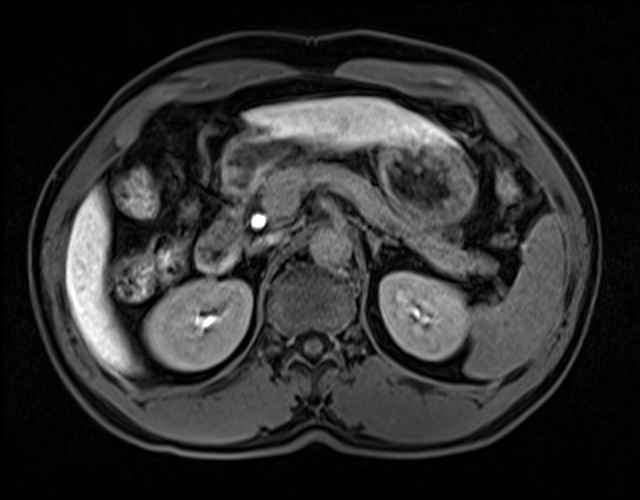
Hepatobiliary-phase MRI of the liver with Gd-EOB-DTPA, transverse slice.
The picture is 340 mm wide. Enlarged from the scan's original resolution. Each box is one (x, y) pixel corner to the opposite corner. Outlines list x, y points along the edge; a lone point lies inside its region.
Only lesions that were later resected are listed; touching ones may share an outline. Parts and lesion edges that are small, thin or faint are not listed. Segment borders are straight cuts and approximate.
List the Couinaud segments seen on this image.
Segments III, V and VI.
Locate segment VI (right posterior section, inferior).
Outline 92,268 101,268 101,295 127,348 133,364 131,369 114,367 102,359 86,339 74,313 66,270.
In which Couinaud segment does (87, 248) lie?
Segment V (right anterior section, inferior).